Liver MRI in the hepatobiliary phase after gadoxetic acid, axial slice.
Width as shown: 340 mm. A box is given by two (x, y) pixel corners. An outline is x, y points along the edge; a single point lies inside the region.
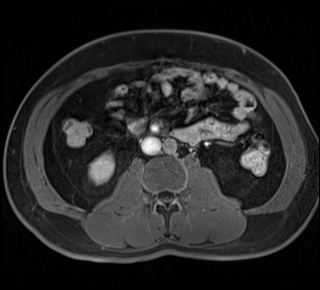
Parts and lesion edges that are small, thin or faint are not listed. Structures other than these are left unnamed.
The right paraspinal musculature lies at (86, 210)-(162, 247). Left paraspinal musculature: (171, 206)-(245, 243).